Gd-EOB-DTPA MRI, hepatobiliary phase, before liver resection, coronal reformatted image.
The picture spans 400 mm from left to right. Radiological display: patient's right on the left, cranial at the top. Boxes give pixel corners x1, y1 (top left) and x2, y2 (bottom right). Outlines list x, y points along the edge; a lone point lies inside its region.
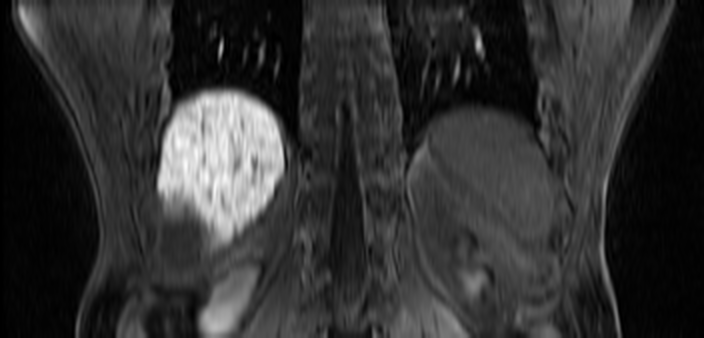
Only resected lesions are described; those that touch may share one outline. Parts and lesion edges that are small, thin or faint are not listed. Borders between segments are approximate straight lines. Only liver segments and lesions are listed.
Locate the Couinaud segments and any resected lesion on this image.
Segment VI lies at (209, 193). Segment VII is seen at (216, 119). The liver lesion is seen at x1=158 y1=206 x2=207 y2=268, in segment VI, measuring 38 mm on this slice, hypointense relative to the liver.